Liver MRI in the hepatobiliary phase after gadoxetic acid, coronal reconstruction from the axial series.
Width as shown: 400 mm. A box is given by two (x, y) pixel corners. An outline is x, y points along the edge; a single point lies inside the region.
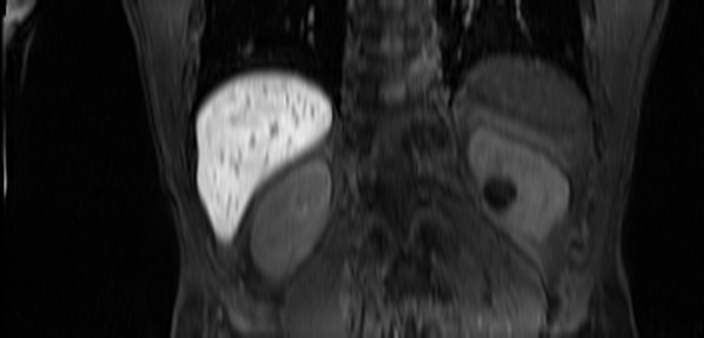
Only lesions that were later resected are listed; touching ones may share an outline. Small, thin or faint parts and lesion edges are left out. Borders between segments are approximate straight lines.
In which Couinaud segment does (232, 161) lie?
Segment VI (right posterior section, inferior).
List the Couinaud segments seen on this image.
Segments VI and VII.
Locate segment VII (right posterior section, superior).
Outline (241, 74) (296, 74) (307, 85) (315, 85) (329, 101) (329, 125) (198, 126) (198, 117) (210, 96).
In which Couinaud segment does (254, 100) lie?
Segment VII (right posterior section, superior).